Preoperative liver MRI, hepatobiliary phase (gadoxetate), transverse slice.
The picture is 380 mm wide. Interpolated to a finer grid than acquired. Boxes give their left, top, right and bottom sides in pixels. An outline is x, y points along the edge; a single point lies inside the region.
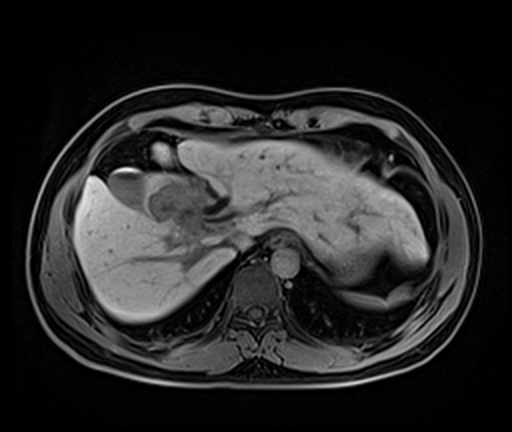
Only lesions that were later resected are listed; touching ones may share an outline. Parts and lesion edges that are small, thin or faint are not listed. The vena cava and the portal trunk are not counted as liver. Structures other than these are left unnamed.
The liver occupies left=72, top=138, right=427, bottom=321 and left=150, top=142, right=171, bottom=165. The spleen is seen at outline (402, 284) (409, 284) (409, 297) (391, 307) (368, 307) (342, 295) (342, 292) (353, 292) (354, 294) (369, 294) (374, 298) (387, 300) (390, 297) (390, 292) (399, 288). Focal liver lesion: left=148, top=184, right=201, bottom=231, 45 mm across on this slice, hypointense relative to the liver.